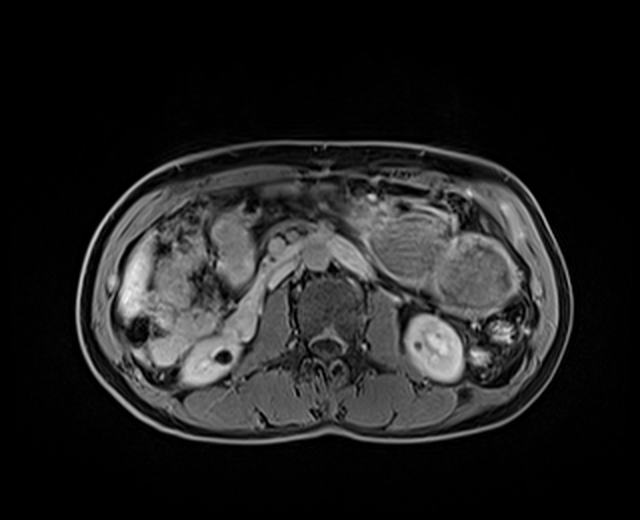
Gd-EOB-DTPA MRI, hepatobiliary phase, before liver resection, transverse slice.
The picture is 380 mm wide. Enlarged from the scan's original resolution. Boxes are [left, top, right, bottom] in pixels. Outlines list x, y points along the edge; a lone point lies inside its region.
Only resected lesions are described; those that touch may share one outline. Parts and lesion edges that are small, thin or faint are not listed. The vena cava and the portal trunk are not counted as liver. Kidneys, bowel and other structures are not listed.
{"liver": "[120, 232, 153, 317]", "right paraspinal muscle group (erector spinae)": "[186, 372, 321, 427]", "left paraspinal muscle group (erector spinae)": "[330, 376, 455, 431]"}
No lesion that was later resected is cut by this slice.